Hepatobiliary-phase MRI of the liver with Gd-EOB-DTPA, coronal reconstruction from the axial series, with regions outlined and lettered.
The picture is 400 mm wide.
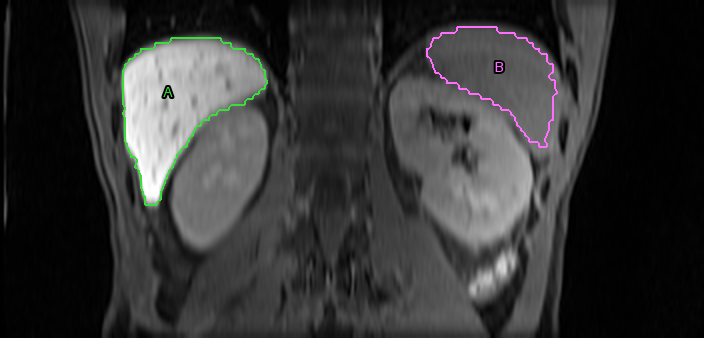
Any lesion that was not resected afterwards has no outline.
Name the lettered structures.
A: liver
B: spleen